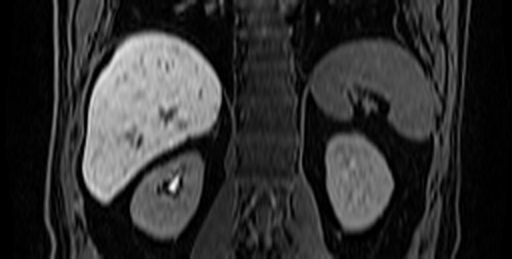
Gd-EOB-DTPA MRI, hepatobiliary phase, before liver resection, coronal reformatted image.
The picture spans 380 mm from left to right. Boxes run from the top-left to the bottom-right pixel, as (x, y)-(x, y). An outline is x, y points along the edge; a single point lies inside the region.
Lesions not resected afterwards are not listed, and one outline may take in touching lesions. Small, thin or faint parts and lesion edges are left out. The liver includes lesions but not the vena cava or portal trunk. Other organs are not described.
The liver is seen at (82, 32)-(221, 201). The spleen lies at (310, 40)-(435, 141).
No resected lesion lies on this slice.